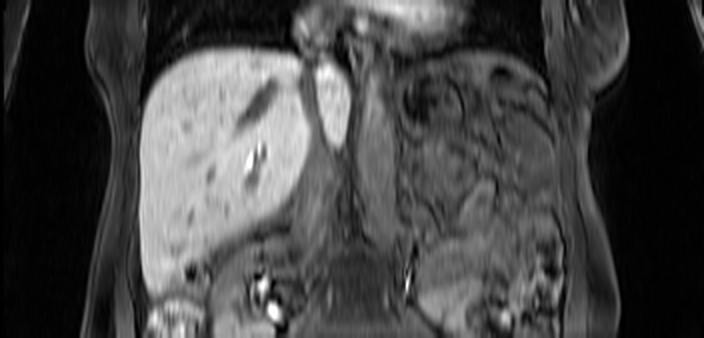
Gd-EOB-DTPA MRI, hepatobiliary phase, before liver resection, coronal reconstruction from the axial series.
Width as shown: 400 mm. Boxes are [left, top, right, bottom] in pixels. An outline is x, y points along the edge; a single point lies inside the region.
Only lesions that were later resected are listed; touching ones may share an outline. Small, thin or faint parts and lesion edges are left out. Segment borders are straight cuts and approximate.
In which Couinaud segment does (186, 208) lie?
Segment 5.
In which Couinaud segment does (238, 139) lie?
Segment 8.
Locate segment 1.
Outline 325,58 338,63 341,72 349,75 353,91 351,120 345,133 347,141 337,147 331,157 320,151 322,143 328,141 326,136 313,136 308,152 300,141 306,121 318,120 314,75.
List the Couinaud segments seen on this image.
Segments 1, 5, 7 and 8.